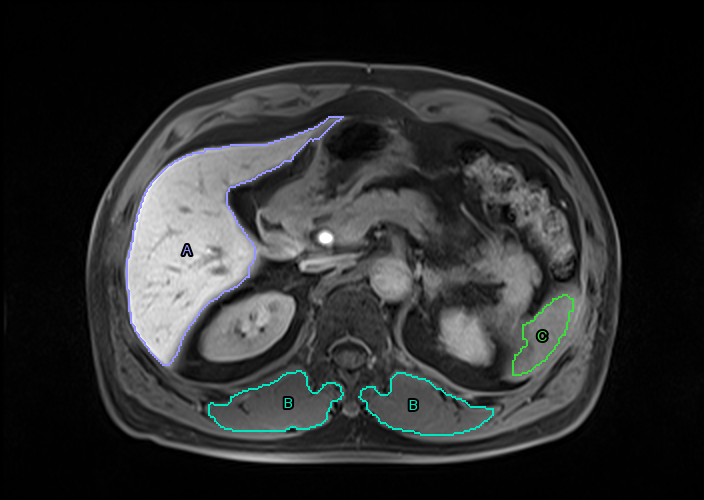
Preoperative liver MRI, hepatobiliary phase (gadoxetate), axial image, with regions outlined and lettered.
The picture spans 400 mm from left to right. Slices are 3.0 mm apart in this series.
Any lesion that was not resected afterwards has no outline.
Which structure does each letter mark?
A: liver
B: back muscle group (paraspinal)
C: spleen